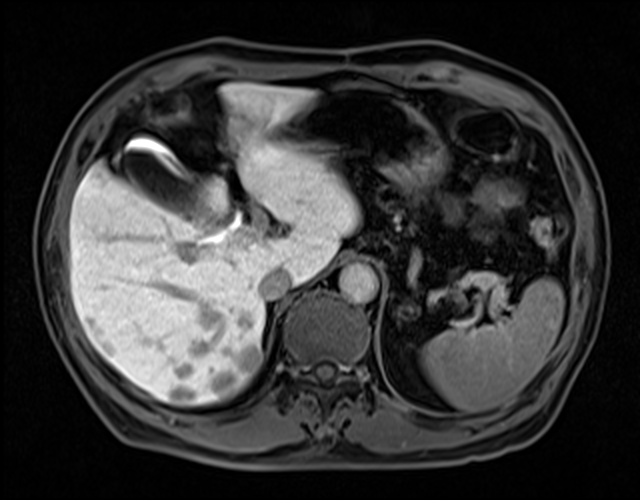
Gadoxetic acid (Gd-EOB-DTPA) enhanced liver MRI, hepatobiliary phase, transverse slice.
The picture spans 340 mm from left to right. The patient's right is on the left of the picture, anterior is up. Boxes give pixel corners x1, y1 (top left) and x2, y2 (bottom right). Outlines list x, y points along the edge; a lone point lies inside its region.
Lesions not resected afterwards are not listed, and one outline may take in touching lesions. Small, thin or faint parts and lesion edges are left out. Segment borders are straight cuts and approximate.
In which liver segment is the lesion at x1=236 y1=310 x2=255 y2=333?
Segment VII.
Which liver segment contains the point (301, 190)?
Segment III (left lateral section, inferior).
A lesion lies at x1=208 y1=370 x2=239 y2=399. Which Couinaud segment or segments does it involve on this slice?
Segment VII.
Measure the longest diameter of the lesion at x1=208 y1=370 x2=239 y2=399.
About 17 mm.
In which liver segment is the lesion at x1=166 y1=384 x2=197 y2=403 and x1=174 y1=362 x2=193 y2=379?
Segment VII.
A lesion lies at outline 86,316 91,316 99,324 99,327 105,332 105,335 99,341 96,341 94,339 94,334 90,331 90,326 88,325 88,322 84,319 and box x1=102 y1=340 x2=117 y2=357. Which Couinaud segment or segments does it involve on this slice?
Segment VII.
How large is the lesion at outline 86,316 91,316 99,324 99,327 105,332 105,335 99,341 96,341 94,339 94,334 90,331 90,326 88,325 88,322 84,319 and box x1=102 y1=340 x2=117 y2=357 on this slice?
About 15 mm (largest piece).
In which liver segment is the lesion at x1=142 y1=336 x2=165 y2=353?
Segment VII.
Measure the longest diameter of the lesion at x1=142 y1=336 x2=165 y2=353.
About 14 mm.
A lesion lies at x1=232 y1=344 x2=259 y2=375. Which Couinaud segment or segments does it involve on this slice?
Segment VII.
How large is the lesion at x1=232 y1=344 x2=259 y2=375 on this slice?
About 17 mm.
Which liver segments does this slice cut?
Segments I, III, IV, VII and VIII.
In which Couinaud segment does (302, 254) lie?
Segment I (caudate lobe).
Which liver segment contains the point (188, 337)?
Segment VII (right posterior section, superior).
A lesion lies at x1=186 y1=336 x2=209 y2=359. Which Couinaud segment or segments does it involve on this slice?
Segment VII.
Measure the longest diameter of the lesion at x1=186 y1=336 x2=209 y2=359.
About 14 mm.
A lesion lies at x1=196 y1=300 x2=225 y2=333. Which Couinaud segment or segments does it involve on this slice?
Segment VII.
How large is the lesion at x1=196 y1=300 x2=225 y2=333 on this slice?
About 18 mm.